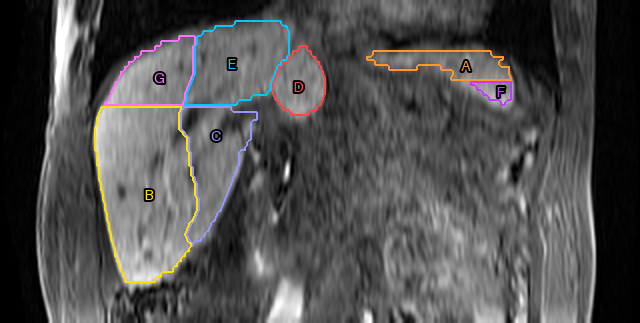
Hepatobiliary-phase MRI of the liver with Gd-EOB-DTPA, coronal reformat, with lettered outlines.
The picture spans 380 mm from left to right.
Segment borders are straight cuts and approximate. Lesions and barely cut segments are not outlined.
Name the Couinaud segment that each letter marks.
A: segment 2
B: segment 6
C: segment 5
D: segment 1
E: segment 8
F: segment 3
G: segment 7